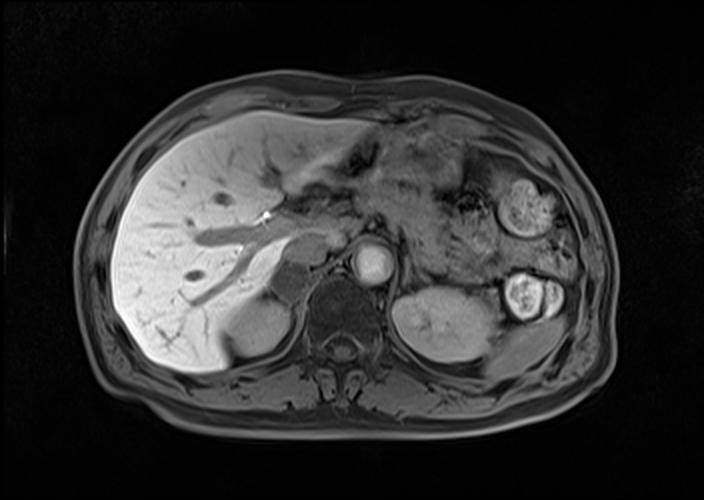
Gadoxetic acid (Gd-EOB-DTPA) enhanced liver MRI, hepatobiliary phase, axial slice.
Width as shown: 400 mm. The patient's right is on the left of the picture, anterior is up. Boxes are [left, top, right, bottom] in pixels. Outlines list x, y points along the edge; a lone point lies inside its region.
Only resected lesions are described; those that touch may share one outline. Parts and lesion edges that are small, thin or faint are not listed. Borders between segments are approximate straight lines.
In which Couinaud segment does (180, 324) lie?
Couinaud segment VII.
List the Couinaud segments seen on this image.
Couinaud segments I, III, IV, VII and VIII.
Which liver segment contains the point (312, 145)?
Couinaud segment III.
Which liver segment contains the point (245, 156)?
Couinaud segment IV.